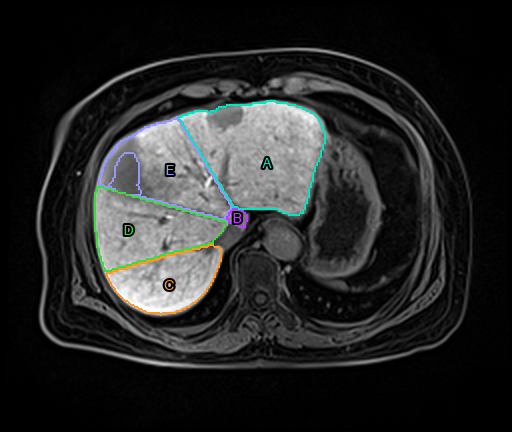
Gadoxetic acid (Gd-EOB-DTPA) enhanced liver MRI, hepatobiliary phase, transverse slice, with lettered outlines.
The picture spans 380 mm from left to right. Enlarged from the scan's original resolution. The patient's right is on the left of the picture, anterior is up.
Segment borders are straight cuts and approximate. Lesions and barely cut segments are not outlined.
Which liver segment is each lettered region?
A: segment II
B: segment I
C: segment VII
D: segment VIII
E: segment IV